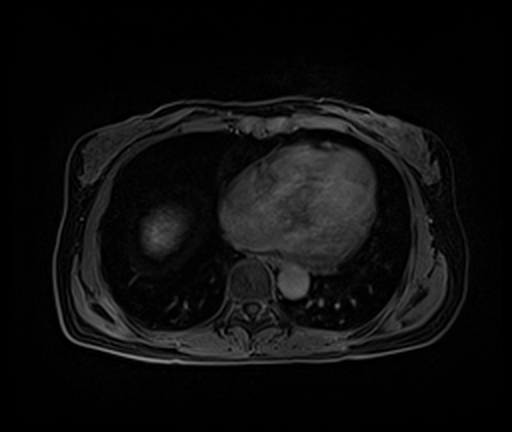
Preoperative liver MRI, hepatobiliary phase (gadoxetate), transverse slice.
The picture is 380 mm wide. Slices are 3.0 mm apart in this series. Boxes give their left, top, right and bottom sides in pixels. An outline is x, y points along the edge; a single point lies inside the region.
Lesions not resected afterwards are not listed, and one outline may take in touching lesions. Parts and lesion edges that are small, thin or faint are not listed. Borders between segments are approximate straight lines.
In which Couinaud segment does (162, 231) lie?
Segment 8.
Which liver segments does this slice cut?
Segment 8.
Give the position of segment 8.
Outline (160, 212) (171, 212) (179, 216) (181, 231) (171, 247) (163, 251) (152, 251) (146, 247) (144, 241) (144, 226) (152, 216).